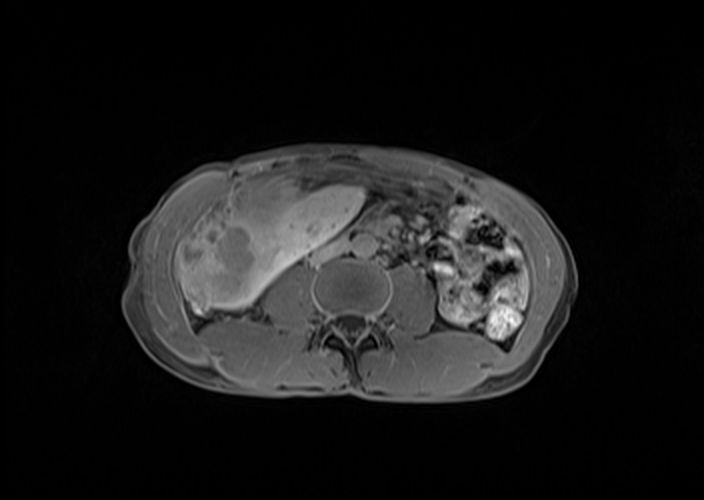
Preoperative liver MRI, hepatobiliary phase (gadoxetate), axial slice.
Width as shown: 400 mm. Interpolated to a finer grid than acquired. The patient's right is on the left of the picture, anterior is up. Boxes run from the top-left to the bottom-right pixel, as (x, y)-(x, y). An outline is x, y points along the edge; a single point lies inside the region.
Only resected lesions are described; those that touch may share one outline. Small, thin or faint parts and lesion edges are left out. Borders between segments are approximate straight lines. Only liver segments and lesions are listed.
Segment 4 lies at outline (326, 186) (359, 186) (365, 192) (365, 199) (359, 213) (347, 225) (322, 241) (294, 205) (294, 200) (304, 194) (321, 192). Segment 5: outline (256, 176) (285, 180) (291, 186) (289, 197) (293, 205) (323, 242) (291, 267) (274, 259) (228, 227) (222, 219) (238, 199) (244, 184). Segment 6 is seen at outline (220, 218) (228, 228) (289, 268) (262, 289) (247, 309) (216, 309) (211, 301) (196, 295) (186, 285) (182, 273) (180, 244) (198, 224). The liver lesion lies at outline (256, 176) (285, 180) (293, 190) (291, 205) (278, 209) (267, 222) (259, 244) (265, 273) (253, 286) (249, 301) (235, 305) (212, 303) (186, 285) (180, 261) (182, 242) (196, 226) (215, 222) (227, 214) (244, 184), lying in segment 6, partly also segment 5, 82 mm across on this slice.